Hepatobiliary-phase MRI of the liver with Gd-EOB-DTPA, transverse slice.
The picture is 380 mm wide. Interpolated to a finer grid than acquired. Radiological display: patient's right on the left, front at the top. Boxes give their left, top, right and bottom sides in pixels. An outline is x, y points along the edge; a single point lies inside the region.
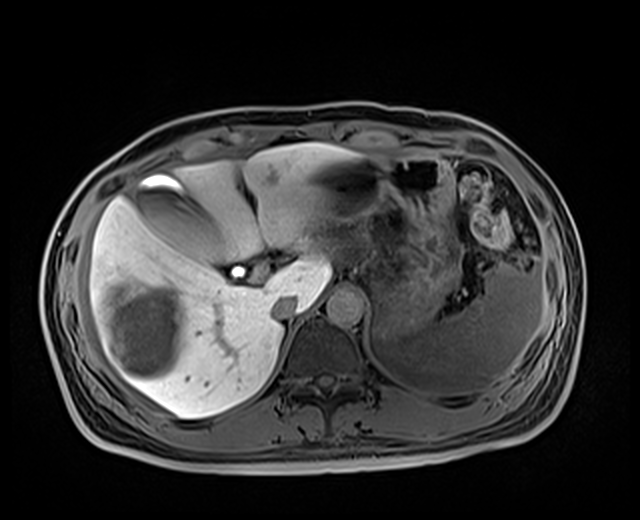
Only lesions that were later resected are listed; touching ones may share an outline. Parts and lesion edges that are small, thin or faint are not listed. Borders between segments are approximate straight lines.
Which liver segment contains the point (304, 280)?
Segment I.
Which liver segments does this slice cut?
Segments I, III, IV, V and VI.
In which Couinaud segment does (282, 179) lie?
Segment III.
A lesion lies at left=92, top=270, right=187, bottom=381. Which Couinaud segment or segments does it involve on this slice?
Segments V and VI.
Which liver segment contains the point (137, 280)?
Segment V.